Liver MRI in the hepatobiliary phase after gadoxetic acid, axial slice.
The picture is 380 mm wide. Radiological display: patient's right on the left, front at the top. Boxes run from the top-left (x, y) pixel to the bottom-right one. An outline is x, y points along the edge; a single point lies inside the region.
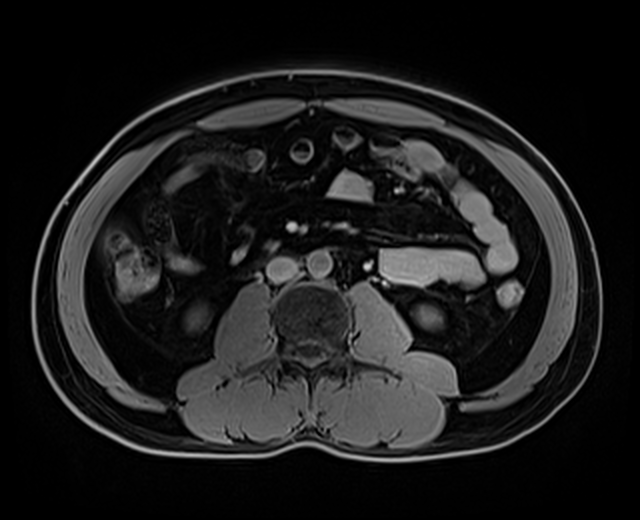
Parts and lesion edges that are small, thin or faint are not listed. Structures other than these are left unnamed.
Located structures:
- Right paraspinal muscle group: outline 234,378 263,378 272,392 284,382 299,382 305,401 297,412 297,421 263,437 242,433 229,441 210,441 200,435 186,415 188,404 200,394 227,388
- Left paraspinal muscle group: outline 360,374 383,374 386,382 395,376 435,398 441,412 435,433 407,445 372,445 340,437 328,429 328,418 316,403 318,386 326,380 347,386